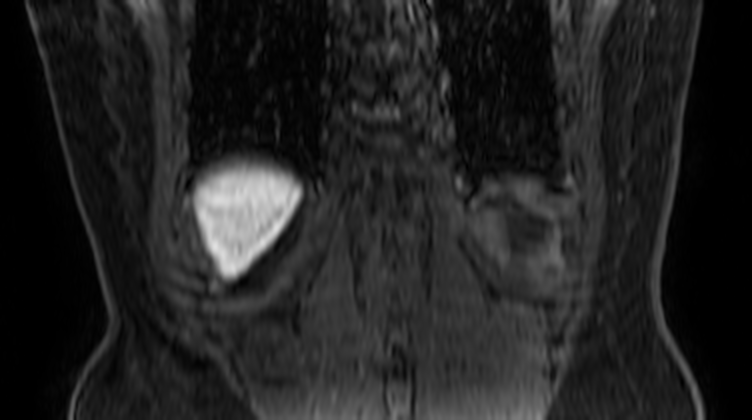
Hepatobiliary-phase MRI of the liver with Gd-EOB-DTPA, coronal reformat.
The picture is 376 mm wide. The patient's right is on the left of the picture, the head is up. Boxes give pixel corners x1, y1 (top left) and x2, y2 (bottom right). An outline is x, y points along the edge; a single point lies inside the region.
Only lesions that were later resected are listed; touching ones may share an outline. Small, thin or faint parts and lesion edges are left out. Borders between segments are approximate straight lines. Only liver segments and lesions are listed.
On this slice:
- S6: x1=198 y1=172 x2=299 y2=275
No lesion that was later resected is cut by this slice.